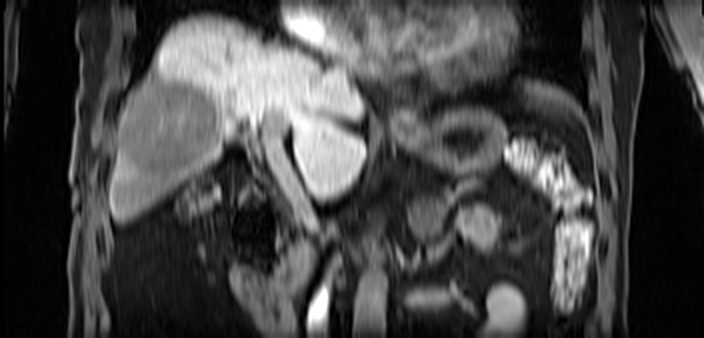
Preoperative liver MRI, hepatobiliary phase (gadoxetate), coronal reformatted image.
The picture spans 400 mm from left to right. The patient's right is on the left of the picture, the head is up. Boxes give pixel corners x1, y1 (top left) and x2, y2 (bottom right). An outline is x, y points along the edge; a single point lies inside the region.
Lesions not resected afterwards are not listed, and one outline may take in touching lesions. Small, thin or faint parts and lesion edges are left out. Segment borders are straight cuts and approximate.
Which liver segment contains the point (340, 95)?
Segment II.
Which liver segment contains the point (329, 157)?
Segment I.
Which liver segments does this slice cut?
Segments I, II, IV, V and VIII.
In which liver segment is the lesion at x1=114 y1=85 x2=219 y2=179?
Segments V and VIII.
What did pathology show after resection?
Hepatocellular carcinoma.